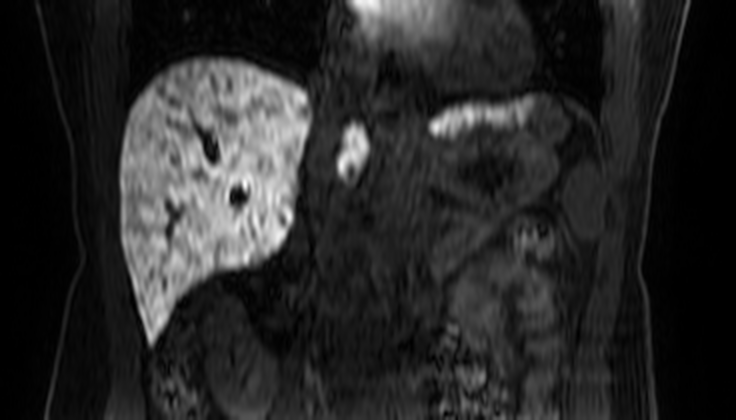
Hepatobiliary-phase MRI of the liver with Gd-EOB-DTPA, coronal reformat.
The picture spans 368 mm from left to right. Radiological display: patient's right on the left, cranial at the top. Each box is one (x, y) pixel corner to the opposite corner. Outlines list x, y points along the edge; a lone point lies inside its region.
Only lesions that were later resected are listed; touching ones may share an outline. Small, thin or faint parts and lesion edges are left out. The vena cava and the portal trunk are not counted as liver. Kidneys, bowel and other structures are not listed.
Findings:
- Liver: outline 189,56 238,56 304,88 311,101 311,142 307,170 295,189 293,214 285,238 258,259 233,263 224,271 212,268 191,279 181,289 181,298 165,313 167,326 151,347 120,238 120,165 128,130 124,125 144,85 and outline 351,128 362,128 369,141 369,154 354,171 346,166 342,158 342,141 and outline 519,96 529,97 529,108 535,100 578,100 587,109 587,114 563,121 573,130 561,131 560,143 543,143 550,137 544,131 535,131 538,125 534,117 525,112 518,123 499,123 496,127 457,127 440,135 428,130 434,117 449,108 504,108 507,100 516,100
- Spleen: outline 579,164 590,164 601,181 601,218 605,222 592,239 579,239 568,218 566,185
- Hepatic lesion: outline 535,100 578,100 587,109 587,114 563,121 573,130 561,131 560,143 543,143 550,137 544,131 535,131 538,125 534,117 526,114; 31 mm across on this slice; hypointense to the surrounding liver